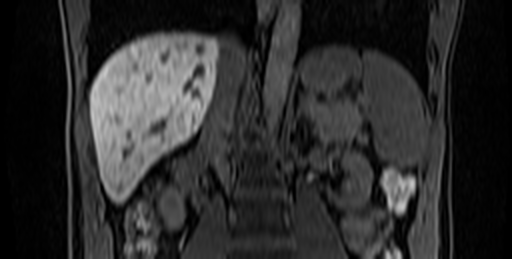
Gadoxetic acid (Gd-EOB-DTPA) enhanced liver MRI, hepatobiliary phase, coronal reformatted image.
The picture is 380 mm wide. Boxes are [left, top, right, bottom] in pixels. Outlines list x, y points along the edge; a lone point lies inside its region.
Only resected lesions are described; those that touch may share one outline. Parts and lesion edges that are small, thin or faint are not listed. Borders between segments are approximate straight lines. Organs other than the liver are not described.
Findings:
- Segment VI: (131, 130)
- Segment VII: (163, 62)